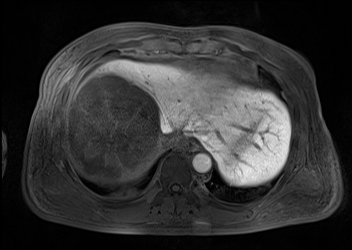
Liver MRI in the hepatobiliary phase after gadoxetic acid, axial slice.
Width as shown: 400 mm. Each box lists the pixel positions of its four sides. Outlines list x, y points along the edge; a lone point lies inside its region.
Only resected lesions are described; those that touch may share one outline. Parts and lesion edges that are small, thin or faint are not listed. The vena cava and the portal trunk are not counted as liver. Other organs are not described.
The liver occupies outline (114, 60) (163, 64) (196, 77) (208, 77) (234, 87) (275, 95) (286, 106) (290, 123) (288, 153) (283, 167) (264, 182) (252, 185) (232, 184) (221, 175) (217, 161) (202, 143) (195, 136) (186, 135) (176, 128) (165, 136) (157, 158) (141, 177) (115, 185) (103, 185) (83, 178) (73, 166) (66, 145) (67, 108) (79, 83) (98, 67). Lesion: outline (103, 72) (116, 73) (145, 89) (159, 110) (161, 130) (158, 150) (148, 169) (140, 174) (121, 178) (112, 185) (99, 184) (77, 170) (69, 150) (67, 137) (68, 113) (74, 92) (80, 82), measuring 130 mm on this slice, hypointense to the surrounding liver.